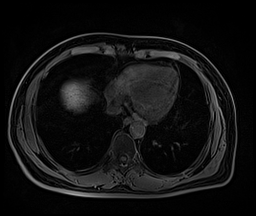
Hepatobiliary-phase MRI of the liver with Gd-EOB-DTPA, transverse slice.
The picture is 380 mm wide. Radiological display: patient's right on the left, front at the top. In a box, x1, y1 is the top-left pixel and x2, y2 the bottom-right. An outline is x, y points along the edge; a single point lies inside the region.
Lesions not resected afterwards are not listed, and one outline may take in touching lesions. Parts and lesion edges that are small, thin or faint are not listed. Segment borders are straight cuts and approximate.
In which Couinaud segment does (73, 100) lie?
Couinaud segment VIII.
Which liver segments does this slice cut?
Couinaud segments IV and VIII.